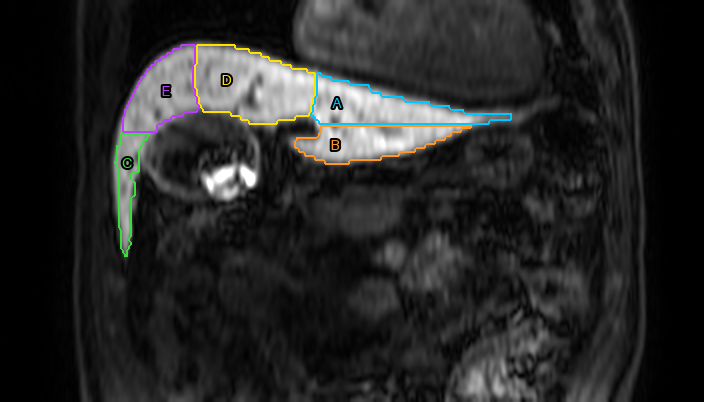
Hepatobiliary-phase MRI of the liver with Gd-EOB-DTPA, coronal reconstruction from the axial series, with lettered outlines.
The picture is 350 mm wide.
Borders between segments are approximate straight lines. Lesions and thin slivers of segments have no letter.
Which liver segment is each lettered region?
A: segment II (left lateral section, superior)
B: segment III (left lateral section, inferior)
C: segment V (right anterior section, inferior)
D: segment IV (left medial section)
E: segment VIII (right anterior section, superior)